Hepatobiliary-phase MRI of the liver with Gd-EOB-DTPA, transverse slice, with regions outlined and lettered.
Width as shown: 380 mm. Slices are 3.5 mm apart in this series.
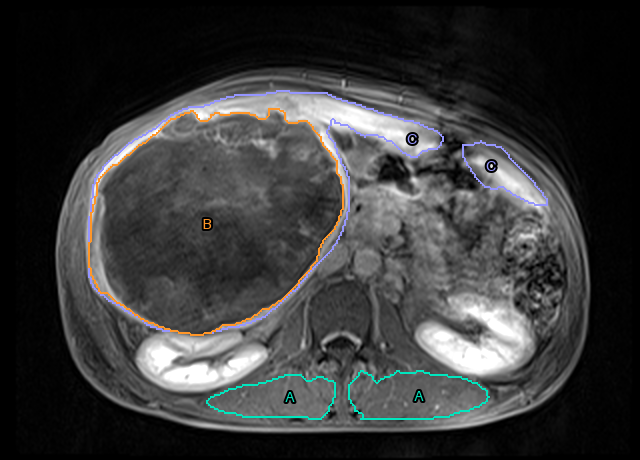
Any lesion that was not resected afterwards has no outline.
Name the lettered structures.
A: paraspinal muscle group
B: hepatic lesion (later resected)
C: liver